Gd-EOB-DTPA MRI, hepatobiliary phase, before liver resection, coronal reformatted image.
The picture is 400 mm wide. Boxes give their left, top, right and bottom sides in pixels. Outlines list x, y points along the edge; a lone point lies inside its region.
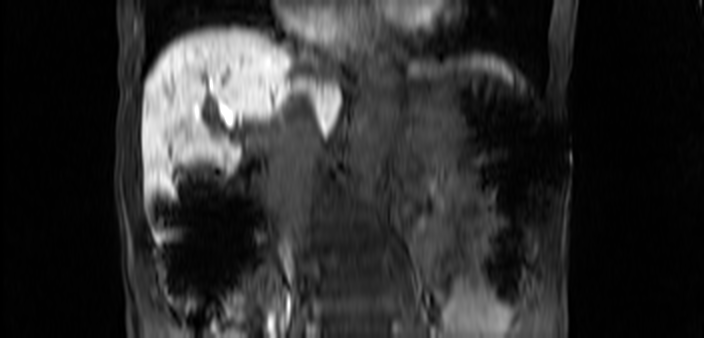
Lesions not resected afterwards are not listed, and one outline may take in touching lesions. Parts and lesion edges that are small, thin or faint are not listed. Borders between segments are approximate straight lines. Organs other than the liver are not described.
Segment I is seen at outline (321, 79) (337, 80) (343, 107) (339, 112) (339, 120) (335, 122) (333, 130) (328, 136) (322, 135) (308, 93) (308, 90) (316, 88). Segment V lies at outline (142, 127) (233, 127) (231, 141) (243, 154) (228, 179) (222, 168) (185, 168) (175, 180) (177, 194) (153, 196) (155, 220) (169, 233) (161, 239) (163, 252) (154, 252) (156, 244) (142, 204). Segment VIII lies at outline (201, 26) (248, 26) (265, 38) (283, 63) (289, 63) (285, 72) (293, 88) (281, 114) (273, 117) (274, 126) (140, 125) (142, 85) (150, 64) (171, 42) (187, 32) (198, 32).